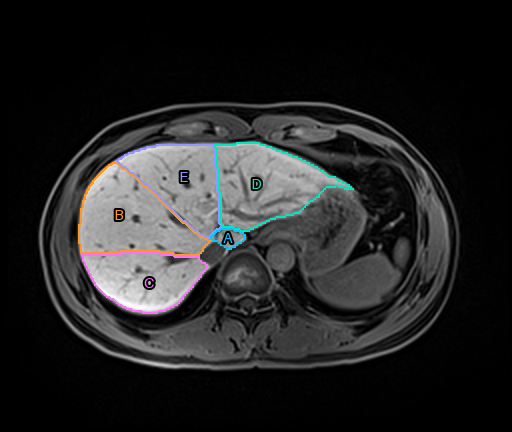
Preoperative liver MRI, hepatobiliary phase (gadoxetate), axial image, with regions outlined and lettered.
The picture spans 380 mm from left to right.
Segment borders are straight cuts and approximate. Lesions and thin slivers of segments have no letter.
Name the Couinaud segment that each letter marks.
A: segment I (caudate lobe)
B: segment VIII (right anterior section, superior)
C: segment VII (right posterior section, superior)
D: segment II (left lateral section, superior)
E: segment IV (left medial section)